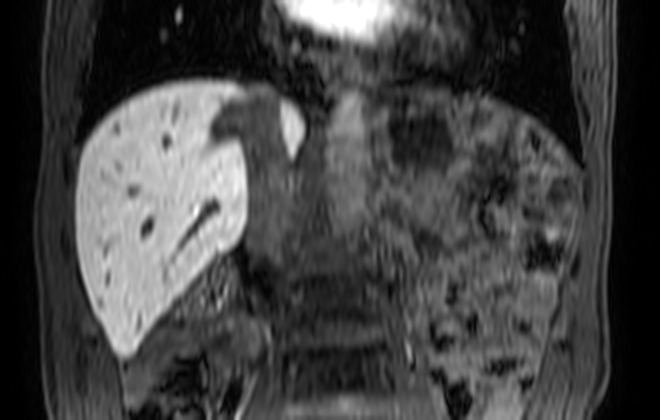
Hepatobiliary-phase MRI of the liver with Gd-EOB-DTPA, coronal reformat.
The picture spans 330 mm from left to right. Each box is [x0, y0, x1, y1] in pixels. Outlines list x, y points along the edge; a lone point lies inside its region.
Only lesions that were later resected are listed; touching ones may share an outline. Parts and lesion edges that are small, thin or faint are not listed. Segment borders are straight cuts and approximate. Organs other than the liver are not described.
Couinaud segment I: [282, 104, 303, 151]. Couinaud segment V lies at [76, 180, 247, 355]. Couinaud segment VII lies at outline 188,80 222,80 225,84 232,84 237,89 237,94 214,118 206,114 210,110 208,105 212,102 210,97 191,87. Couinaud segment VIII lies at [78, 80, 245, 179].
No lesion that was later resected is cut by this slice.